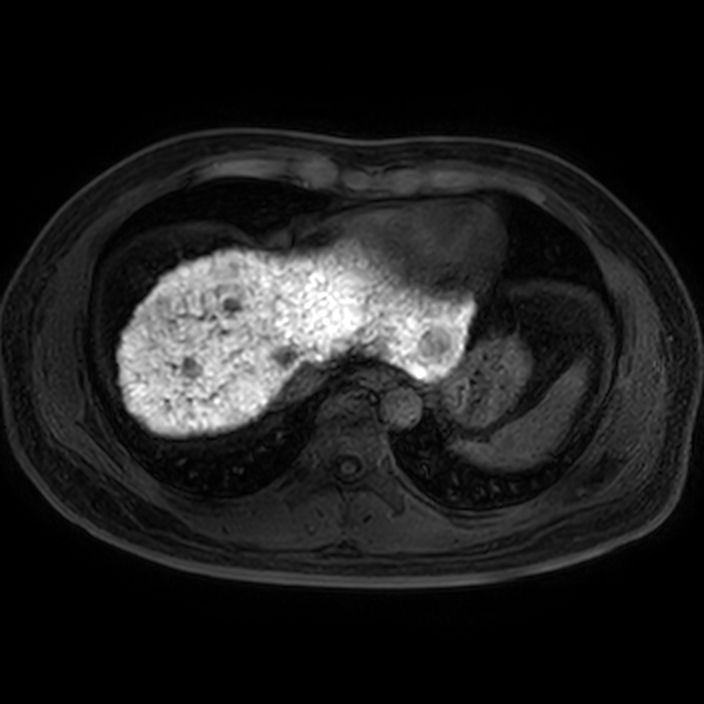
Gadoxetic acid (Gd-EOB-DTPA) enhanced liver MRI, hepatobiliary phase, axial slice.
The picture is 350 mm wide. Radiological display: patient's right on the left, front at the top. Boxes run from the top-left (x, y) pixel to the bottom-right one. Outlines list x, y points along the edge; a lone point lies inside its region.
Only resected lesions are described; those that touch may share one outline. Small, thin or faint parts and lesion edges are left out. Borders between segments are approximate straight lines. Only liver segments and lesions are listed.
Segment II (left lateral section, superior) lies at outline 340,244 355,244 377,256 395,268 404,284 432,298 471,294 473,309 465,345 461,357 447,373 414,375 359,343 323,359 296,361 256,256 287,262 333,250. Segment IV (left medial section) lies at outline 226,252 251,254 257,260 297,362 285,377 140,309 168,274. Segment VII (right posterior section, superior) occupies outline 272,392 275,393 253,415 241,423 215,429 198,429 187,433 156,431. Segment VIII (right anterior section, superior) occupies outline 138,310 283,381 271,393 152,429 128,407 120,383 118,350.
No lesion that was later resected is cut by this slice.